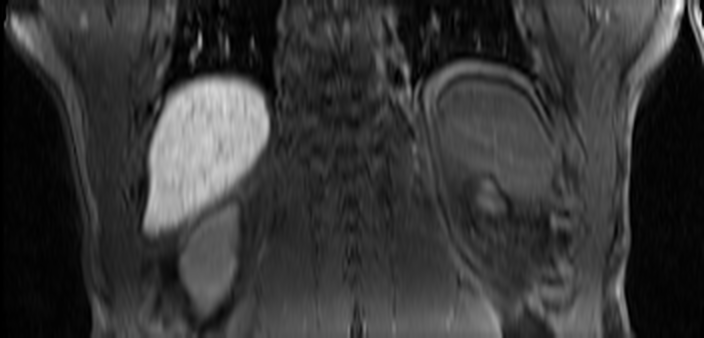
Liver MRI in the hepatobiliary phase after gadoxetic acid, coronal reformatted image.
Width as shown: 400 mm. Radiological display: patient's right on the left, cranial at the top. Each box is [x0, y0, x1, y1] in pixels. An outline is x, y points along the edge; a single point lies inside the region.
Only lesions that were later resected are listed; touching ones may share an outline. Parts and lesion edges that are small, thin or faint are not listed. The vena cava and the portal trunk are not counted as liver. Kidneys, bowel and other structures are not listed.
The liver lies at [144, 79, 267, 231]. The spleen lies at [446, 85, 551, 194].